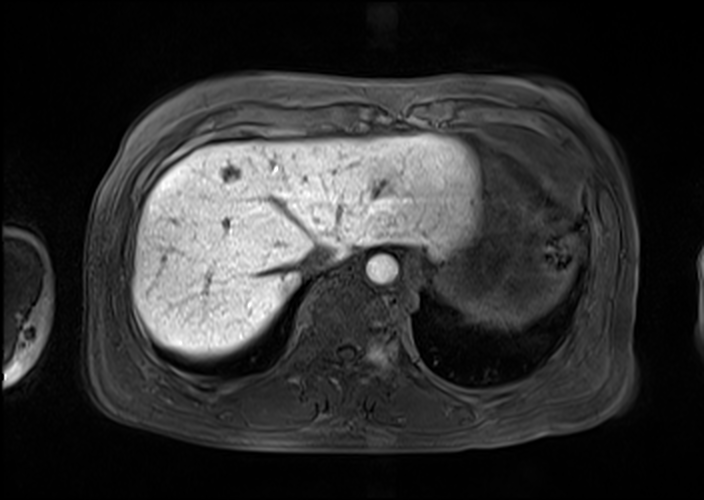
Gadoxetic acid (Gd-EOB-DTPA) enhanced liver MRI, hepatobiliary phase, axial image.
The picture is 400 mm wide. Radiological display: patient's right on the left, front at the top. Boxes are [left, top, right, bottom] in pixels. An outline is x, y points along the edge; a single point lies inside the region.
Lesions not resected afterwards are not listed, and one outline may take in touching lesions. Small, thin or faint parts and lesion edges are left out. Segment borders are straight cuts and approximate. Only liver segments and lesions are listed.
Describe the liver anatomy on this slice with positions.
S1: outline 326,234 339,234 347,238 353,244 353,247 345,257 336,257 336,254 325,243 320,241 320,238. S2: outline 424,134 449,138 461,144 473,160 479,203 469,237 447,255 434,257 425,245 417,243 384,241 354,245 347,237 334,233 328,191 328,142. S4 occupies outline 314,140 327,142 329,156 327,191 333,233 321,237 306,229 220,145. S7 lies at outline 270,270 297,270 299,279 271,319 247,341 225,353 192,355 164,345 146,325 134,299 136,276 253,274. S8 is seen at outline 218,144 317,239 297,260 297,269 136,275 138,228 152,190 190,154.
No lesion that was later resected is cut by this slice.